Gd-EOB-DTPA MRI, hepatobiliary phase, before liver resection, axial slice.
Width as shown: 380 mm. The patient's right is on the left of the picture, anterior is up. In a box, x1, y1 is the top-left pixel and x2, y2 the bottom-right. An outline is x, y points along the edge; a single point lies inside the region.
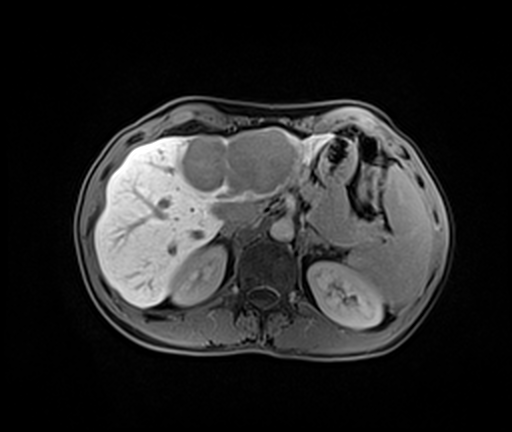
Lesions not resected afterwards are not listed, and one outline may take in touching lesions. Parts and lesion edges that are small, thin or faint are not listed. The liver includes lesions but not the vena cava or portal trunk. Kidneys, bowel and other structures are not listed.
Anatomy and findings:
- Liver: outline 272,128 300,142 320,134 329,139 307,163 297,166 293,181 279,189 247,199 224,195 216,201 213,215 221,222 219,229 181,262 167,295 145,307 130,303 106,279 94,239 106,209 108,182 128,154 164,138 219,136 233,140 240,134
- Spleen: outline 392,164 401,166 413,187 419,190 431,222 431,255 427,271 419,289 405,303 392,303 375,279 346,261 354,248 368,242 385,244 396,235 384,217 384,180 386,170
- Right paraspinal muscle group (erector spinae): outline 220,312 233,314 233,323 236,326 242,318 253,318 257,322 259,332 255,341 244,339 241,343 208,343 205,347 186,345 175,339 168,339 154,329 156,322 191,324 203,322
- Left paraspinal muscle group (erector spinae): outline 284,314 289,316 290,328 294,327 298,316 307,316 330,330 367,334 375,336 375,341 365,349 355,351 300,351 295,347 276,347 276,340 270,337 270,322
- Liver lesion: outline 260,130 279,130 295,148 295,167 291,175 271,193 244,191 241,195 228,195 225,185 200,191 184,181 182,156 192,138 219,136 224,144 229,144 248,132; measuring 87 mm on this slice; hypointense relative to the liver